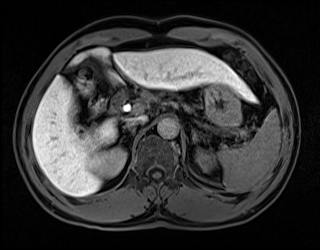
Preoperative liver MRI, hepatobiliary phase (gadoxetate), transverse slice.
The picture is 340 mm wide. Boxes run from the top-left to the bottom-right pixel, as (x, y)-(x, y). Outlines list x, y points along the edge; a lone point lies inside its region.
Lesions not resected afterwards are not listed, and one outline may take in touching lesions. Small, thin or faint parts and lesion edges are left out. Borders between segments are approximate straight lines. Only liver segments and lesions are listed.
S3 occupies outline (171, 48) (194, 49) (220, 60) (245, 84) (255, 100) (246, 98) (231, 85) (219, 81) (201, 82) (176, 89) (146, 86) (130, 77) (114, 58) (116, 53) (121, 52) (149, 52). S4 lies at outline (96, 48) (105, 48) (108, 50) (109, 54) (107, 60) (102, 60) (96, 55) (90, 53) (77, 63) (72, 63) (72, 60) (77, 55). S5 is seen at (33, 76)-(74, 133) and (99, 119)-(115, 130). S6 lies at (33, 129)-(115, 196).
No lesion that was later resected is cut by this slice.